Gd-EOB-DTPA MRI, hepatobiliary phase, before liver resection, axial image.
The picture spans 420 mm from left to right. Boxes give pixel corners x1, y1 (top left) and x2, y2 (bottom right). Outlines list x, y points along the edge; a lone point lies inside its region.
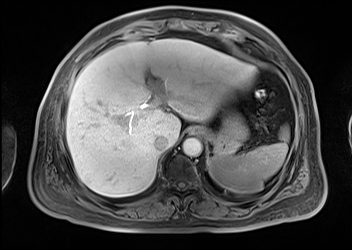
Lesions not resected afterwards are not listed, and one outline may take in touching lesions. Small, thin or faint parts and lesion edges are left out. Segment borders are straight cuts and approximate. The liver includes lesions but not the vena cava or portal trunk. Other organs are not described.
The liver is seen at outline 160,39 203,45 257,71 246,88 223,99 205,121 184,118 170,106 173,93 164,80 147,72 142,80 148,90 146,105 179,119 178,138 170,146 162,133 156,135 153,146 159,156 144,189 120,196 99,193 82,180 68,147 67,109 75,81 92,60 112,47. The spleen is seen at outline 284,126 288,127 288,137 284,142 287,147 283,160 277,170 261,181 259,189 228,188 209,171 212,159 224,161 243,157 268,145 282,143 280,135.